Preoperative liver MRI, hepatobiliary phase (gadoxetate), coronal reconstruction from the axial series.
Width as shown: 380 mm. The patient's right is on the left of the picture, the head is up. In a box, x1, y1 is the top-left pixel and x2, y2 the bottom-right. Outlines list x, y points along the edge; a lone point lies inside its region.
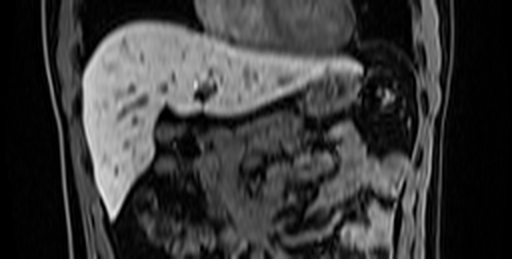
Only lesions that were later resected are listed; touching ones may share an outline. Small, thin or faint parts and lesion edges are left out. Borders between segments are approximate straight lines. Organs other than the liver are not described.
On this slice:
- Couinaud segment II: outline 228,45 231,49 259,49 261,53 289,53 291,57 349,57 357,65 363,65 363,71 360,76 354,72 325,72 304,84 216,84 226,67
- Couinaud segment III: outline 218,85 301,87 293,88 282,96 275,96 265,104 251,108 249,112 233,112 231,116 222,116 220,112 208,112 204,108 208,98 218,91
- Couinaud segment IV: outline 161,20 166,24 182,24 190,32 200,32 202,36 222,40 227,45 227,59 219,79 215,84 199,84 193,90 193,99 199,106 195,112 176,112 174,108 164,104 162,99
- Couinaud segment V: outline 84,105 161,106 153,122 151,134 153,156 149,164 133,179 131,189 127,191 114,218 110,217 96,184 94,163 84,128
- Couinaud segment VIII: outline 135,20 159,21 159,83 163,104 84,104 82,82 98,45 111,32 115,32 123,24 133,24
No lesion that was later resected is cut by this slice.